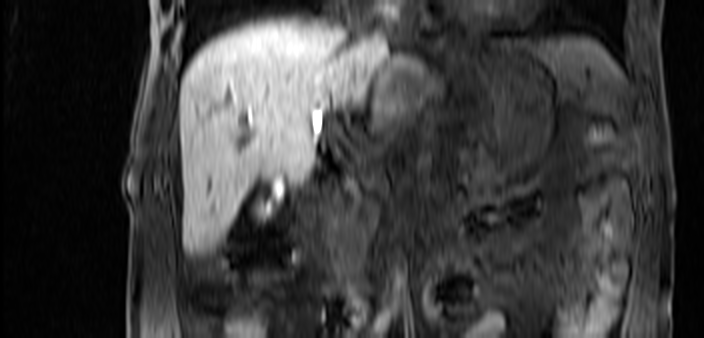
Preoperative liver MRI, hepatobiliary phase (gadoxetate), coronal reformat.
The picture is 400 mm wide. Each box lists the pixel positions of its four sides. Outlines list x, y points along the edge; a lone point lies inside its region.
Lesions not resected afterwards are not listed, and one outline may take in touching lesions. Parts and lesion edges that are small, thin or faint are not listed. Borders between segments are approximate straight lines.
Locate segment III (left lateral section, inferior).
Outline (372, 116) (430, 116) (431, 120) (401, 120) (390, 131) (375, 131).
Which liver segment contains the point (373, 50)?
Segment I (caudate lobe).
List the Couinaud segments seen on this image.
Segments I, II, III, IV, V and VIII.
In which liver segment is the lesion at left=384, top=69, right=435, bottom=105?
Segment II.